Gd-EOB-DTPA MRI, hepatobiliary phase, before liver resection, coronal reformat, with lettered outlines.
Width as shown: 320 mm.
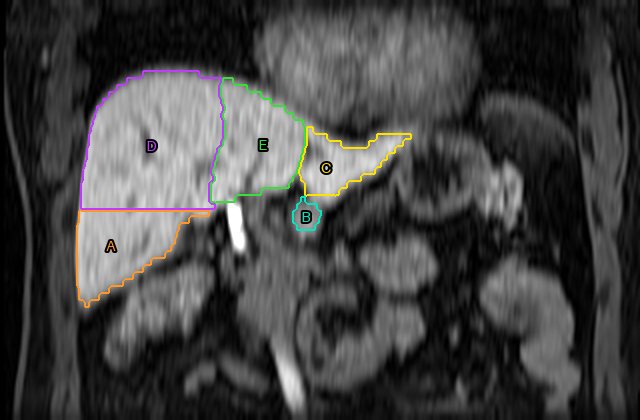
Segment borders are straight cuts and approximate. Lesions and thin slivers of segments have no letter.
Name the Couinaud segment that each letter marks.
A: segment V
B: segment I
C: segment II
D: segment VIII
E: segment IV